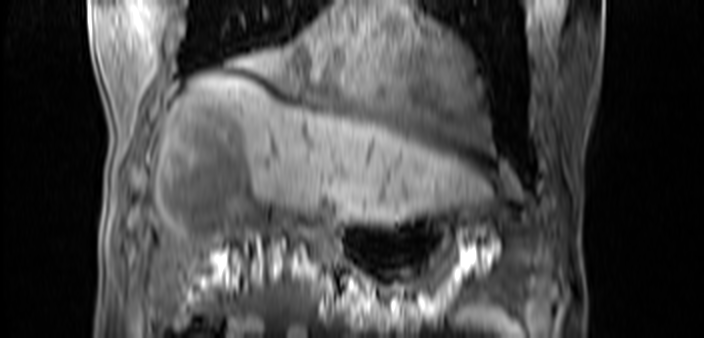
Gd-EOB-DTPA MRI, hepatobiliary phase, before liver resection, coronal reformat.
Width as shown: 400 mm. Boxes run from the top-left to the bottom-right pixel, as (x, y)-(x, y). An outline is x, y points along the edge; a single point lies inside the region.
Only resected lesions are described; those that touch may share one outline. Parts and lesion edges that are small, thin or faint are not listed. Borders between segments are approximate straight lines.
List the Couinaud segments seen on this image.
Couinaud segments II, III, IV, V and VIII.
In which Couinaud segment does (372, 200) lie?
Couinaud segment III.
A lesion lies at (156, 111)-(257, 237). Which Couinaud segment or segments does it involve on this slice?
Couinaud segments V and VIII.
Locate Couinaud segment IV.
Outline (262, 85) (279, 106) (308, 111) (311, 116) (330, 116) (353, 133) (355, 151) (345, 178) (339, 180) (333, 199) (323, 200) (314, 210) (293, 210) (290, 205) (262, 199).
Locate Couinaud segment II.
Outline (333, 116) (374, 121) (377, 127) (388, 127) (401, 137) (414, 137) (427, 148) (458, 158) (479, 178) (347, 179) (356, 138) (338, 120) (332, 120).
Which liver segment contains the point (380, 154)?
Couinaud segment II.